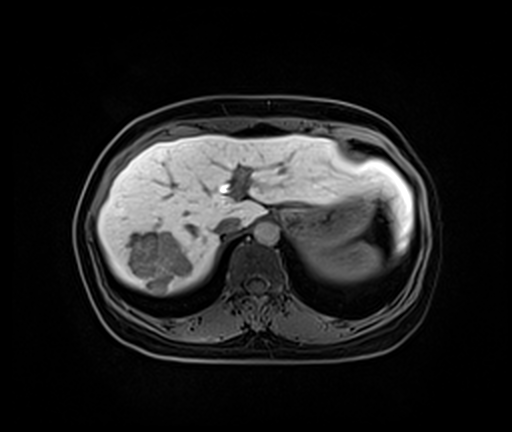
Preoperative liver MRI, hepatobiliary phase (gadoxetate), transverse slice.
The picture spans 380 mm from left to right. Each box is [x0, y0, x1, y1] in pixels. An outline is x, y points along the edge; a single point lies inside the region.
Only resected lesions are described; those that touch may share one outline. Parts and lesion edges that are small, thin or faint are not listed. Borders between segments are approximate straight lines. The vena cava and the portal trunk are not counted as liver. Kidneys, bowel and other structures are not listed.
The liver occupies outline 206,134 244,140 292,134 325,138 352,164 379,160 409,192 411,225 400,241 392,202 383,193 331,203 264,203 265,213 247,225 224,217 215,226 219,243 201,279 167,293 126,283 114,273 98,233 100,210 114,180 150,146. The spleen is seen at [312, 244, 379, 279]. The lesion is seen at [126, 230, 193, 293], located in segment VII, longest diameter 54 mm here, hypointense relative to the liver.